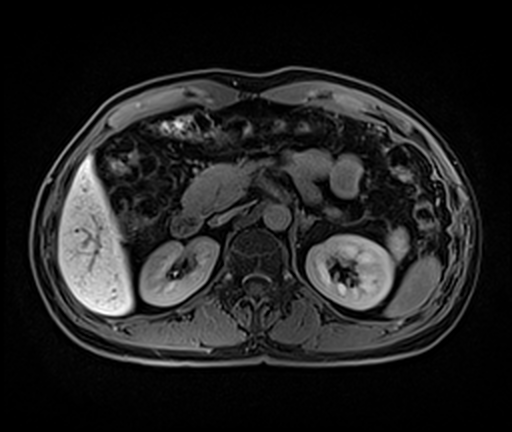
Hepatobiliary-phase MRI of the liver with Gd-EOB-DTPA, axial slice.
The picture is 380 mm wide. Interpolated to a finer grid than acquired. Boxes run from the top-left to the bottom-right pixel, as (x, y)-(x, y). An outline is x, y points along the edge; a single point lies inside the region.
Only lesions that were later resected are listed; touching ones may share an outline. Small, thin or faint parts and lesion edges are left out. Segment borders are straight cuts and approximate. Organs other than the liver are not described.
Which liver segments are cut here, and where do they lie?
Couinaud segment V: (58, 158)-(123, 269). Couinaud segment VI lies at (62, 258)-(131, 315).
No resected lesion lies on this slice.